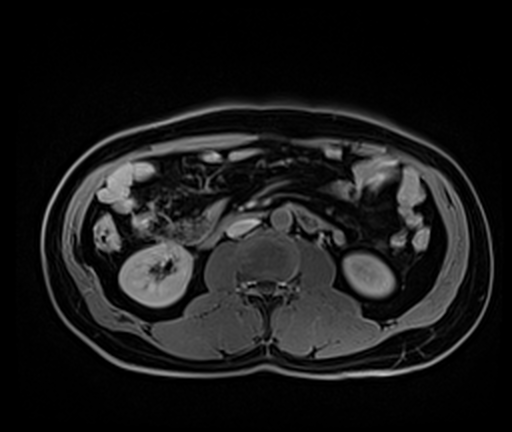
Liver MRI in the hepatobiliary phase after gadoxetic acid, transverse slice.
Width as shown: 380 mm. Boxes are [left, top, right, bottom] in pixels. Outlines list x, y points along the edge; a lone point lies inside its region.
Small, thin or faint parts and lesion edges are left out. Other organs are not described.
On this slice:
- Right back muscle group (paraspinal): [152, 296, 263, 357]
- Left back muscle group (paraspinal): [270, 304, 379, 357]